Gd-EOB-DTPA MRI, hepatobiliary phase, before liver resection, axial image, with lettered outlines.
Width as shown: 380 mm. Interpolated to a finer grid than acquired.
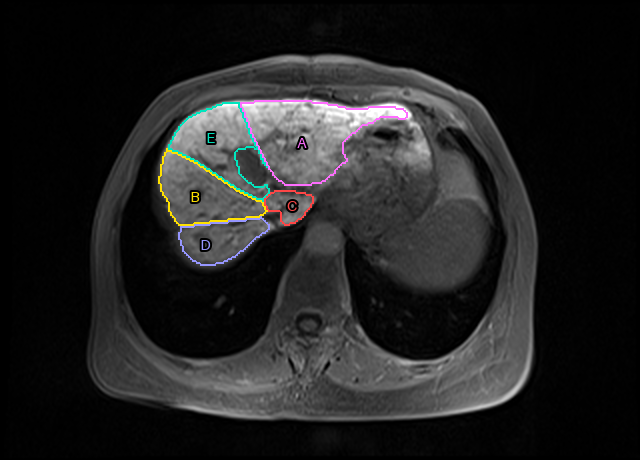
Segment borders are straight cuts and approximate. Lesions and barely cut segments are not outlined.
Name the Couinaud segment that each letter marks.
A: segment III
B: segment VIII
C: segment I
D: segment VII
E: segment IV